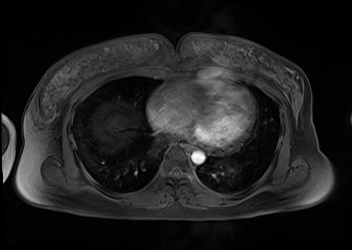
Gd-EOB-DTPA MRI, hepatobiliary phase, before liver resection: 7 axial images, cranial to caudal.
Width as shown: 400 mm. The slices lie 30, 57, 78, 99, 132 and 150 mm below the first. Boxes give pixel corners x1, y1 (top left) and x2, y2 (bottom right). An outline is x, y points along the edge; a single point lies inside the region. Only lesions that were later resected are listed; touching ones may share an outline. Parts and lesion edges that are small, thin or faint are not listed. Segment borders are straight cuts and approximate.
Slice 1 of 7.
Cuts S8.
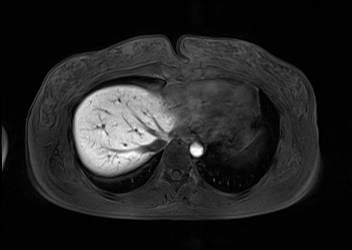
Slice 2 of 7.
Cuts S2, S4, S7 and S8.
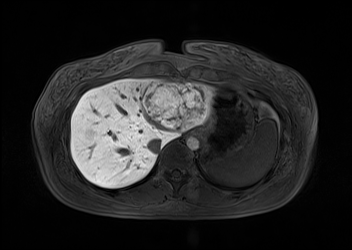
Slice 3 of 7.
Cuts S1, S2, S4, S7 and S8. Lesion at x1=143 y1=83 x2=211 y2=130, in S2, extending into S4, measuring 80 mm on this slice.
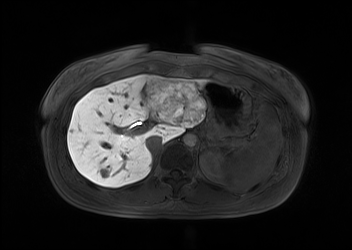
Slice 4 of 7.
Cuts the liver. Lesion at x1=149 y1=79 x2=207 y2=128, longest diameter 72 mm here.
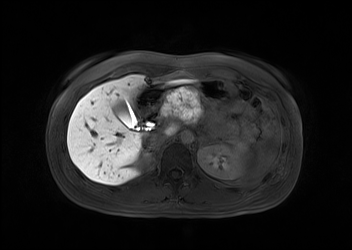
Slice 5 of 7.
Cuts the liver. Lesion at x1=159 y1=86 x2=203 y2=124, 51 mm across on this slice.
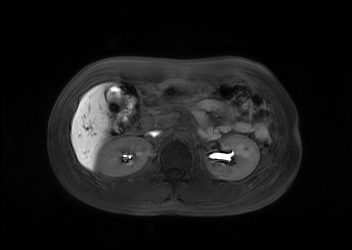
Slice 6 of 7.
Cuts S5 and S6.
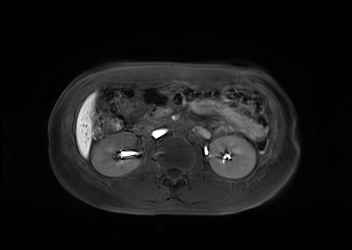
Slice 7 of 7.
Cuts the liver.
Impression: lesion, up to 82 mm across; later resected. Pathology result on record: focal nodular hyperplasia.